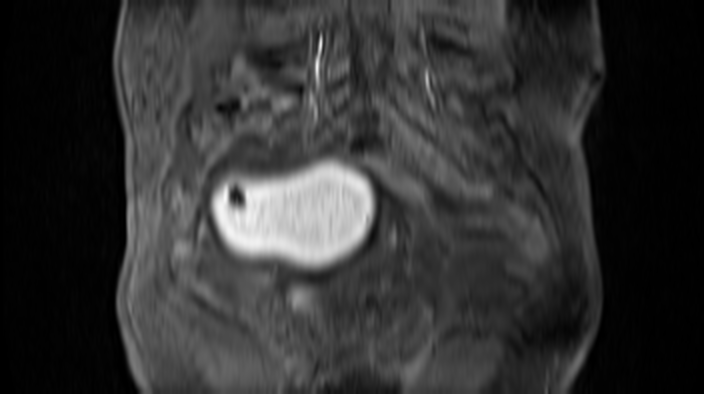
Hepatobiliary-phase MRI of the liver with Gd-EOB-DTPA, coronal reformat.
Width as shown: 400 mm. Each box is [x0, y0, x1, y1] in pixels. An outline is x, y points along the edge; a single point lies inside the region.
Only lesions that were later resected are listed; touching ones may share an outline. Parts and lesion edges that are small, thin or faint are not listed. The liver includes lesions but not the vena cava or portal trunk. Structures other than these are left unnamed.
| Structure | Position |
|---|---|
| liver | outline 321,160 356,166 377,192 371,198 375,220 365,229 369,238 353,247 356,258 341,258 338,264 307,270 290,258 271,264 268,258 235,258 232,251 224,250 208,201 221,179 288,179 291,172 318,166 |
This slice passes through no resected lesion.